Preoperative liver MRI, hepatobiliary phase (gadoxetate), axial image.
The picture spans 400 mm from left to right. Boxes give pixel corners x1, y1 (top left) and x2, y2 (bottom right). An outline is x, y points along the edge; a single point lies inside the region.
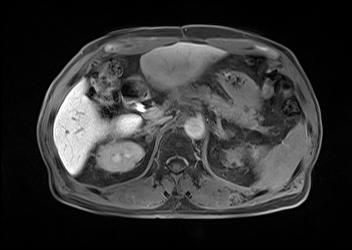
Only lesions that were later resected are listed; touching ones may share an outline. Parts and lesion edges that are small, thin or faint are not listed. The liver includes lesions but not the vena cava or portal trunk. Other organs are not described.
The liver lies at outline 82,79 85,79 86,87 84,95 90,101 96,113 103,121 106,121 108,124 113,124 124,114 135,114 139,116 142,124 130,134 112,136 97,141 89,150 83,167 76,173 76,175 74,175 70,174 60,159 52,136 56,114 62,102 and box x1=140 y1=42 x2=228 y2=91. The spleen is seen at x1=258 y1=126 x2=303 y2=181. Right back muscle group (paraspinal): x1=109 y1=179 x2=174 y2=207. The left back muscle group (paraspinal) is seen at (209, 196).
No resected lesion lies on this slice.